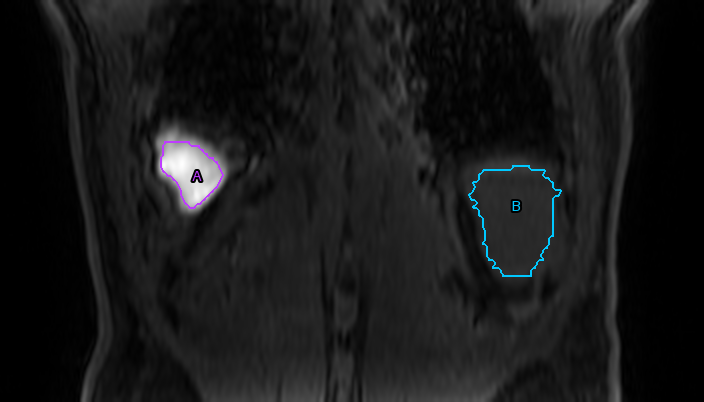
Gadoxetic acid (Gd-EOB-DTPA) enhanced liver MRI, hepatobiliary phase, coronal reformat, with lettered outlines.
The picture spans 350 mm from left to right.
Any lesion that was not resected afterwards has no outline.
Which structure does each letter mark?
A: liver
B: spleen